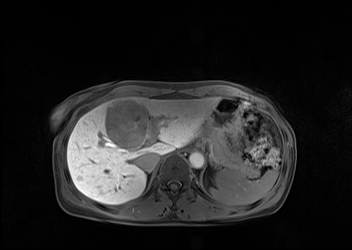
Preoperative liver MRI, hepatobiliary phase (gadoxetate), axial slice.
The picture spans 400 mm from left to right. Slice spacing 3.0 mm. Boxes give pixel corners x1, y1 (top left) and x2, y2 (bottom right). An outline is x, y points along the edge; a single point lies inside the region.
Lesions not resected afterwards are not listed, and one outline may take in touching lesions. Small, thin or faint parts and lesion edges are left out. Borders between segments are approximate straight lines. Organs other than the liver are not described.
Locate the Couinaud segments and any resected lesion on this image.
Segment I (caudate lobe): outline 156,143 164,143 168,146 174,148 172,150 163,154 160,154 156,152 149,152 148,151 149,148. Segment II (left lateral section, superior): x1=158 y1=98 x2=218 y2=147. Segment IV (left medial section) occupies outline 124,98 143,98 151,101 157,101 159,131 155,129 141,145 141,147 121,141 116,137 79,122 81,117 99,105 115,99. Segment VII (right posterior section, superior) occupies outline 135,165 144,171 145,184 141,193 129,201 120,204 106,204 85,195 76,187 76,186. Segment VIII (right anterior section, superior): outline 78,121 84,126 116,138 126,144 148,149 148,152 136,158 133,161 133,165 129,167 75,185 67,164 67,146 73,129. The focal liver lesion occupies x1=105 y1=99 x2=150 y2=149, in segment IV, measuring 58 mm on this slice, hypointense to the surrounding liver.